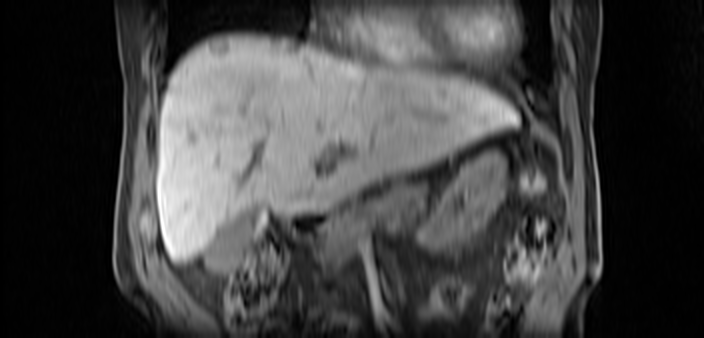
Gd-EOB-DTPA MRI, hepatobiliary phase, before liver resection, coronal reconstruction from the axial series.
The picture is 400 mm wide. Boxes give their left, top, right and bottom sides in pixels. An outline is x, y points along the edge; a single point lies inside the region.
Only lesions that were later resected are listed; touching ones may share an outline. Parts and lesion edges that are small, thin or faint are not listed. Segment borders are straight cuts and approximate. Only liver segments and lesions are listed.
Segment II is seen at (401, 108). Segment III: (364, 161). Segment IV lies at (315, 97). Segment V lies at (197, 192). Segment VIII lies at (217, 102). Liver lesion: left=206, top=37, right=231, bottom=57, in segment VIII, longest diameter 15 mm here.